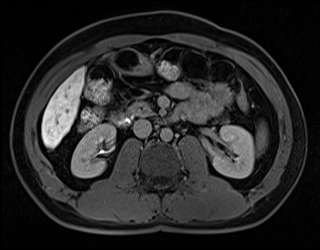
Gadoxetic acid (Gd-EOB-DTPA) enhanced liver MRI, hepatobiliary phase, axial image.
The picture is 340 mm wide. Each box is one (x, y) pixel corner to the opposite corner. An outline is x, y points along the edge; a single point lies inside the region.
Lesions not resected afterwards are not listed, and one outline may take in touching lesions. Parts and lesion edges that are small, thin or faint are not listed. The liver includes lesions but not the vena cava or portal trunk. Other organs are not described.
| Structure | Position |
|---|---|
| liver | outline 80,68 84,69 83,84 72,122 56,145 52,147 48,146 45,144 42,136 42,122 45,110 60,85 |
| spleen | (257, 124) to (266, 152) |
| right paraspinal muscle group | (78, 188) to (157, 221) |
| left paraspinal muscle group | (165, 189) to (244, 221) |
No lesion that was later resected is cut by this slice.